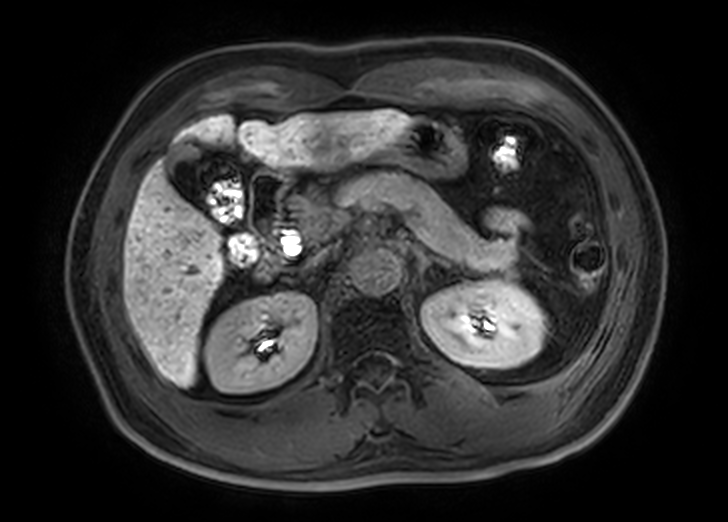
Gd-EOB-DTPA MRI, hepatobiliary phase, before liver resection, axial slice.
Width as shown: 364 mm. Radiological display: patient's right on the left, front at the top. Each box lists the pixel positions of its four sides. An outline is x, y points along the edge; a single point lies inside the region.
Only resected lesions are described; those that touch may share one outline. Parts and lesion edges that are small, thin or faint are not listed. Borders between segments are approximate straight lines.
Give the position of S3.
Outline (372, 110) (397, 110) (409, 118) (409, 123) (391, 141) (365, 155) (352, 157) (339, 171) (318, 171) (313, 165) (268, 163) (248, 151) (238, 135) (248, 122) (275, 126) (300, 114).
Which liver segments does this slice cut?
S3, S4, S5 and S6.
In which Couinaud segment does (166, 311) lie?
S6.
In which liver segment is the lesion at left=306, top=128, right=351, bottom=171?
S3.
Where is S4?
Outline (214, 116) (229, 116) (231, 118) (233, 122) (233, 135) (229, 139) (208, 141) (207, 139) (202, 139) (197, 135) (188, 133) (188, 130) (198, 122) (213, 118).
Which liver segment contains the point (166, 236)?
S5.